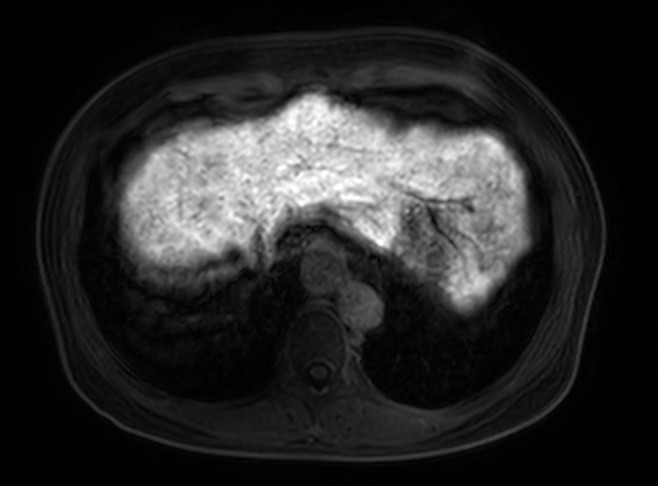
Liver MRI in the hepatobiliary phase after gadoxetic acid, axial image.
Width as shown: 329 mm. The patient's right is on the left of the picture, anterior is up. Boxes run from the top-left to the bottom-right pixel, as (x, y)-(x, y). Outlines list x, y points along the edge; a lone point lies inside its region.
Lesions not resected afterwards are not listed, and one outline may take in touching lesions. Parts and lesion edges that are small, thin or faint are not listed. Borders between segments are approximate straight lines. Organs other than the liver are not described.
Couinaud segment II: outline (302, 96) (369, 108) (396, 134) (487, 132) (505, 144) (525, 178) (527, 247) (485, 309) (464, 313) (444, 299) (444, 274) (464, 255) (464, 216) (439, 201) (405, 208) (395, 255) (374, 251) (323, 211) (284, 215) (260, 116). Couinaud segment IV is seen at outline (258, 116) (283, 208) (283, 215) (275, 222) (275, 249) (140, 153) (146, 144) (172, 132). Couinaud segment VII: outline (220, 256) (223, 257) (218, 259) (215, 263) (207, 267) (202, 267) (201, 269) (196, 269) (195, 271) (188, 271) (187, 273) (152, 273) (151, 271) (146, 271) (152, 268) (173, 266) (174, 264) (185, 264) (186, 262) (219, 258) and outline (266, 248) (273, 248) (273, 253) (265, 261) (256, 263) (255, 265) (242, 265) (241, 263) (232, 261) (228, 257) (232, 254) (243, 254) (244, 252) (253, 252) (254, 250) (265, 250). Couinaud segment VIII is seen at outline (138, 152) (269, 247) (142, 269) (122, 249) (118, 239) (118, 184).
This slice passes through no resected lesion.